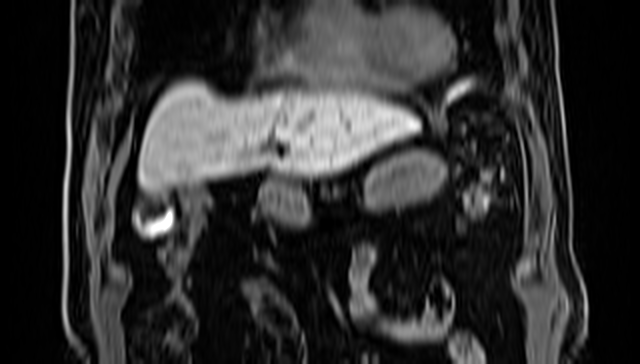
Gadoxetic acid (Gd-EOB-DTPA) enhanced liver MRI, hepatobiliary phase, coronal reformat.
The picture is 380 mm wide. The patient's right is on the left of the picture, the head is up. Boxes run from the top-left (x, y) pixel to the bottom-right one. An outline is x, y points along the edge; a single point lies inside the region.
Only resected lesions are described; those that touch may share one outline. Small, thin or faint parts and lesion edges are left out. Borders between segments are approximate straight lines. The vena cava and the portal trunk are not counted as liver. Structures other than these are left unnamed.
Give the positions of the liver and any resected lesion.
Liver: box (136, 76) to (425, 206) and outline 457,76 472,76 475,84 469,87 468,95 459,95 456,100 451,100 447,105 444,97 448,94 452,82.
No resected lesion lies on this slice.